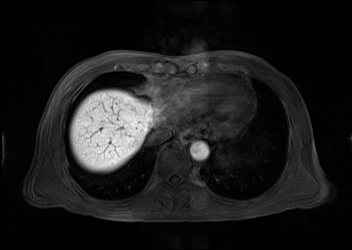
Gadoxetic acid (Gd-EOB-DTPA) enhanced liver MRI, hepatobiliary phase, axial image.
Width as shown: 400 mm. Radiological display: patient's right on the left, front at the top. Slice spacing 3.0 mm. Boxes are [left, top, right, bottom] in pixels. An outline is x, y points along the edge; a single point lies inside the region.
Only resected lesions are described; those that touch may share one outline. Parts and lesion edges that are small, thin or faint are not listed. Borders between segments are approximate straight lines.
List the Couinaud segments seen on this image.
Segments IV, VII and VIII.
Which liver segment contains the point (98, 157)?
Segment VII.